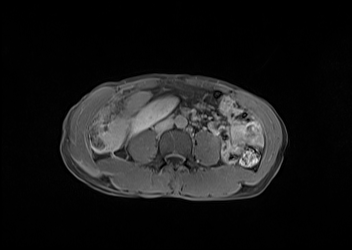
Gadoxetic acid (Gd-EOB-DTPA) enhanced liver MRI, hepatobiliary phase, transverse slice.
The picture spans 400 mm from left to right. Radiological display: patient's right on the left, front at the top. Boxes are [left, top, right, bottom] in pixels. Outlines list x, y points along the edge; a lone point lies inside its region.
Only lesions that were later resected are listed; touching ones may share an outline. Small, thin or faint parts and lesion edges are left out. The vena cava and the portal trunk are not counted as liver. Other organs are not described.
Liver: outline 160,97 178,97 178,101 167,116 137,134 130,136 138,116 149,104.